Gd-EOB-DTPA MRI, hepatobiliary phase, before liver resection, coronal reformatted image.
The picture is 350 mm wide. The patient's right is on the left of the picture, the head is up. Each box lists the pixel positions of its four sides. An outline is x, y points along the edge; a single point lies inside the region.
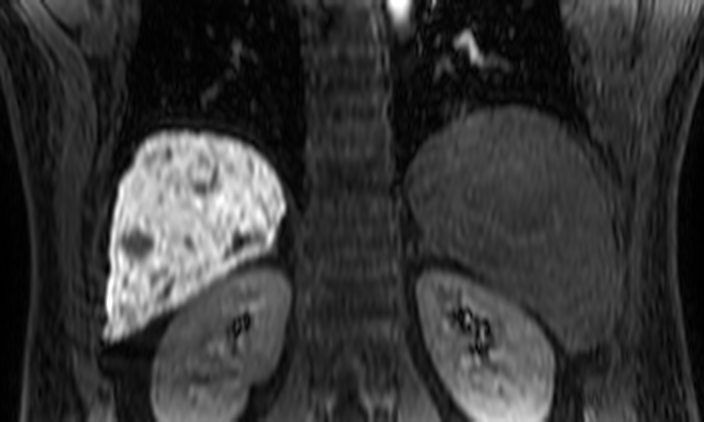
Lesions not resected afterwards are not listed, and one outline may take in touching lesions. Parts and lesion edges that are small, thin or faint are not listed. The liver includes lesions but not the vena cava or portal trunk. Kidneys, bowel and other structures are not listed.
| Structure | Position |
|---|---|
| liver | left=100, top=133, right=285, bottom=337 |
| spleen | left=412, top=109, right=611, bottom=353 |
No lesion that was later resected is cut by this slice.